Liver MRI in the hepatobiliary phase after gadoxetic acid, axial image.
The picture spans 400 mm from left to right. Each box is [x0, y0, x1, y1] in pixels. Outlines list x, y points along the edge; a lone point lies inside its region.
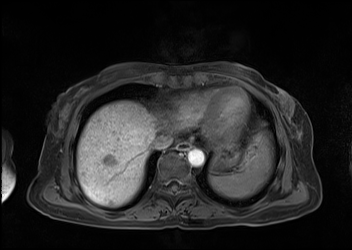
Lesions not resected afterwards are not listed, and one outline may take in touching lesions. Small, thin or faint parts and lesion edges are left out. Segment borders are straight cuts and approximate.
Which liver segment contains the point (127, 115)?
S4.
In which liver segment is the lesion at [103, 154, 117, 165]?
S7.
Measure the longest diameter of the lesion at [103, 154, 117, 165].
About 18 mm.
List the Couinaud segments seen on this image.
S4, S7 and S8.
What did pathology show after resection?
Hepatocellular carcinoma.